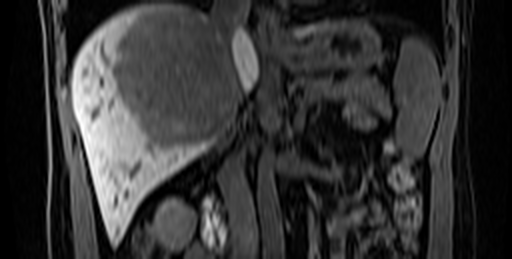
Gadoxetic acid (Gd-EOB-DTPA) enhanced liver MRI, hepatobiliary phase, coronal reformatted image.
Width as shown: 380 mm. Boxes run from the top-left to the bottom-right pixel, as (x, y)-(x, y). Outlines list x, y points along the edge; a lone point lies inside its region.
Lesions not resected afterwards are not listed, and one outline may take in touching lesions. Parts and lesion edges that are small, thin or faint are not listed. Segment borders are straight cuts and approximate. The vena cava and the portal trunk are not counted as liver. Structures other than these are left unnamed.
Liver: outline (140, 0) (175, 0) (177, 4) (190, 4) (197, 12) (204, 12) (221, 33) (230, 52) (236, 29) (244, 28) (255, 49) (257, 79) (250, 88) (245, 88) (241, 81) (235, 86) (239, 99) (227, 128) (223, 128) (202, 153) (143, 195) (114, 245) (102, 217) (74, 108) (72, 82) (76, 57) (82, 45) (111, 16) (117, 16). Spleen: outline (411, 36) (420, 36) (425, 41) (427, 51) (435, 61) (437, 69) (433, 120) (429, 126) (431, 132) (420, 157) (408, 156) (400, 144) (396, 128) (402, 98) (396, 91) (394, 82) (402, 45). The lesion occupies outline (137, 8) (204, 12) (233, 61) (239, 99) (225, 128) (202, 141) (200, 149) (153, 149) (140, 122) (118, 99) (122, 82) (114, 79) (114, 65) (120, 59) (116, 45), located in Couinaud segment VII, extending into Couinaud segment VI, longest diameter 114 mm here, hypointense relative to the liver.